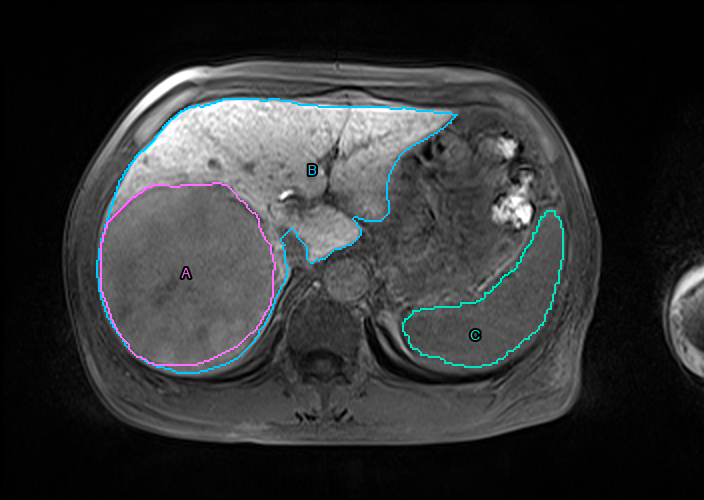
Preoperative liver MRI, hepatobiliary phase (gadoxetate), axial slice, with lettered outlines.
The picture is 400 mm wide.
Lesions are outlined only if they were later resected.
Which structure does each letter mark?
A: hepatic lesion (later resected)
B: liver
C: spleen